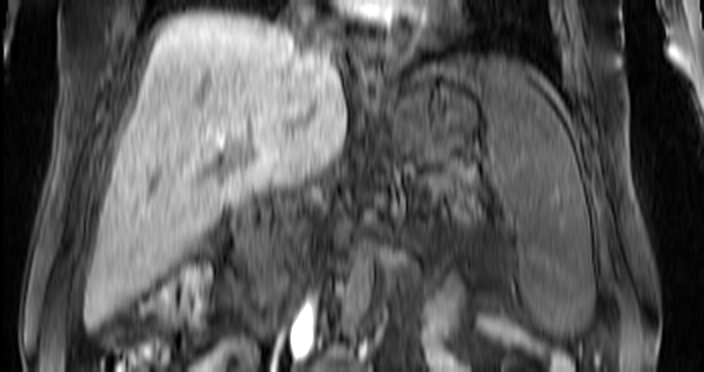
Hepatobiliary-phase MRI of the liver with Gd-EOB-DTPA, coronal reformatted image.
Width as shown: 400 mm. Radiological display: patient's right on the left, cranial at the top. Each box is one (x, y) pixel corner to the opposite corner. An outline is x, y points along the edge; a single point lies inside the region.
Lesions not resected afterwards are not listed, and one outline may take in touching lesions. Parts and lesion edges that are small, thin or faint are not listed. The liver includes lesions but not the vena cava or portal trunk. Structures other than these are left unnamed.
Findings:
- Liver: outline 191,6 234,6 265,23 280,23 307,58 311,52 330,52 345,100 345,143 332,168 299,173 296,185 269,185 246,202 225,202 202,243 185,243 168,272 151,278 138,295 127,295 120,307 111,307 89,336 82,309 120,140 138,103 156,36 169,17
- Spleen: (484, 70) to (595, 336)